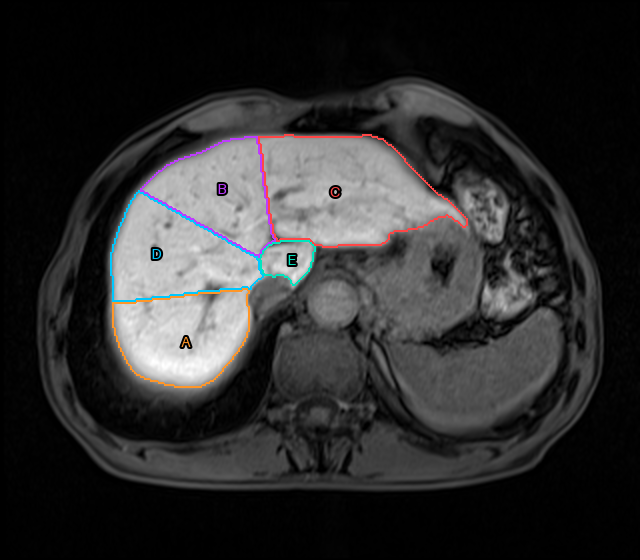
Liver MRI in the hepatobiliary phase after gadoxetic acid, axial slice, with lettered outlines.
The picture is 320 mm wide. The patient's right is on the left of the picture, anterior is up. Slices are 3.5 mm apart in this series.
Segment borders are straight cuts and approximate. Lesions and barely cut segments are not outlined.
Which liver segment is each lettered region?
A: Couinaud segment VII
B: Couinaud segment IV
C: Couinaud segment II
D: Couinaud segment VIII
E: Couinaud segment I